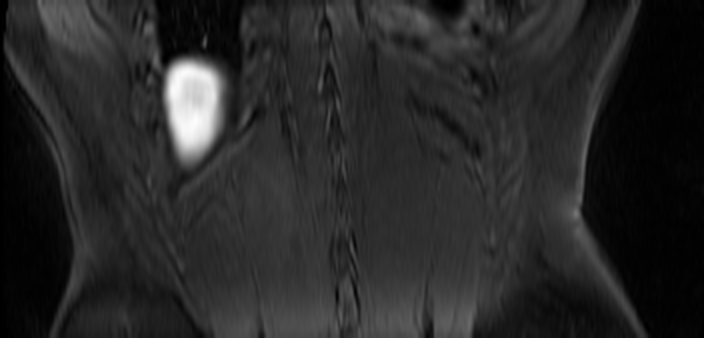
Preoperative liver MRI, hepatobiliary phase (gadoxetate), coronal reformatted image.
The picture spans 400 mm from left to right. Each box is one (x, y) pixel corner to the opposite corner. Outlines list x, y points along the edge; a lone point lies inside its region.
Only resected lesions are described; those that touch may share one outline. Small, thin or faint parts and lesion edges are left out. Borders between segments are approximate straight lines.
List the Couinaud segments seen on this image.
Segments 6 and 7.
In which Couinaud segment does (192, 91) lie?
Segment 7.